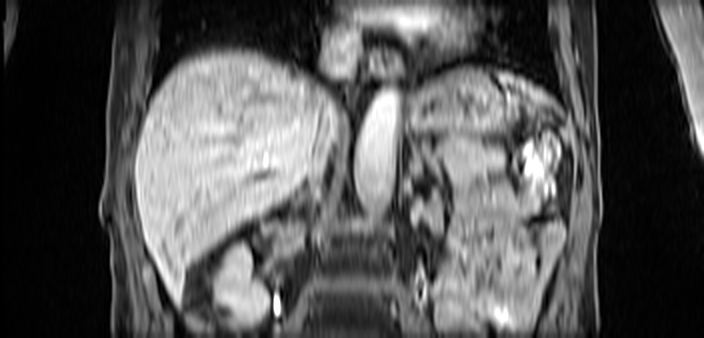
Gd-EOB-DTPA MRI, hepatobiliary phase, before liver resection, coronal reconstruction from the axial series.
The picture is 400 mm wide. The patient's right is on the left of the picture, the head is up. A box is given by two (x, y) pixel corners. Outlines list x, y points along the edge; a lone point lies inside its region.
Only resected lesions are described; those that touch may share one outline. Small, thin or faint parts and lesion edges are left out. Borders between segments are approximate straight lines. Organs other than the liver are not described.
{"Couinaud segment V": "(187, 201)", "Couinaud segment VIII": "(213, 102)"}